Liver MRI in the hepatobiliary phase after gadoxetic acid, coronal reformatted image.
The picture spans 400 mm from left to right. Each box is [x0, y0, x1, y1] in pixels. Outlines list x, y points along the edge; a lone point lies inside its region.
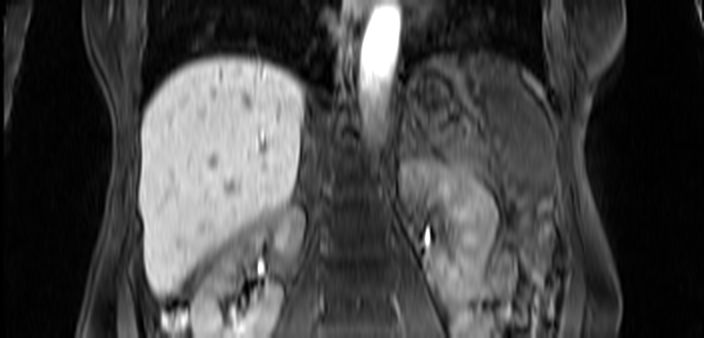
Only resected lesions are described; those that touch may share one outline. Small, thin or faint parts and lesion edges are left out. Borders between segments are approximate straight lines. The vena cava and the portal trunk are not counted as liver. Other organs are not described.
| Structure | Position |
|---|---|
| liver | [138, 58, 303, 295] |
| spleen | outline 481,63 510,63 517,70 521,88 534,95 535,104 545,112 551,133 551,172 542,189 512,172 508,133 498,130 490,114 498,107 489,105 486,91 472,83 |
No lesion that was later resected is cut by this slice.